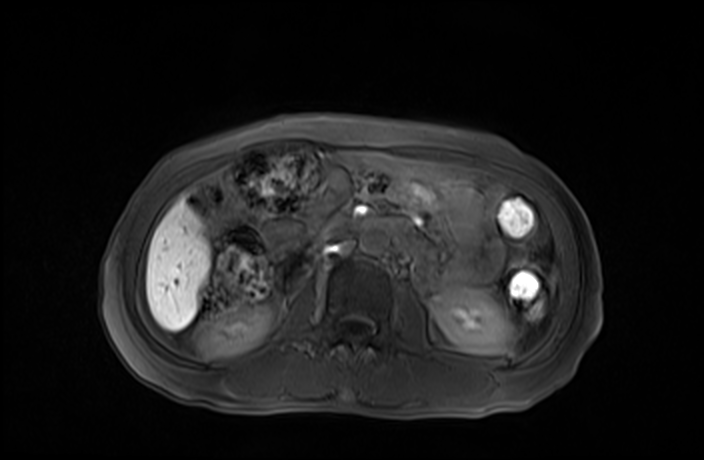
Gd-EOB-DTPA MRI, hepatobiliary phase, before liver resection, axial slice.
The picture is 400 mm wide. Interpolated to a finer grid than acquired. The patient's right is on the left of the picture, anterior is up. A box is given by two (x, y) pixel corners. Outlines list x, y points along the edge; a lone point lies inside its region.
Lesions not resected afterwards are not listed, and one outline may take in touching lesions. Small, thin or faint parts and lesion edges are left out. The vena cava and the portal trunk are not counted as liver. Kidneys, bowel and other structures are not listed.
The liver is seen at outline (180, 200) (191, 210) (203, 232) (209, 261) (201, 282) (199, 309) (193, 321) (181, 331) (170, 331) (160, 327) (152, 317) (146, 293) (146, 270) (150, 244) (158, 224) (168, 208). The right paraspinal musculature lies at (265, 378). The left paraspinal musculature is seen at (408, 378).